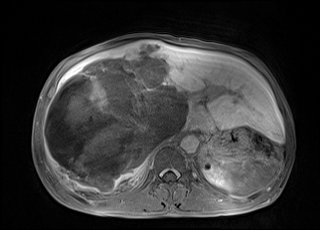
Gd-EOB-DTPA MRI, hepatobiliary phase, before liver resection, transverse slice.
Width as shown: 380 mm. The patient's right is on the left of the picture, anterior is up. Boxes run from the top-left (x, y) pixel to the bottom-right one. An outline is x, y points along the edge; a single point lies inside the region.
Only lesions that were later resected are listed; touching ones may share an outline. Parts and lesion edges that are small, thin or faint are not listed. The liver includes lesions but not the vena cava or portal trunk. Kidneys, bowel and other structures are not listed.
Liver: outline 138,41 156,41 184,48 217,51 244,60 266,80 272,98 282,114 285,140 278,143 249,124 229,127 218,127 215,124 211,130 204,132 197,128 186,129 164,141 131,179 112,192 102,193 66,185 52,167 46,153 43,140 46,107 63,76 81,60. The spleen occupies outline 250,158 260,160 265,165 274,163 279,166 279,170 270,180 255,189 254,191 243,194 238,193 229,185 224,177 223,166 227,163 233,162 241,163. Focal liver lesion: outline 141,42 156,44 160,48 149,56 163,57 170,65 162,83 187,91 186,123 132,172 122,173 112,191 99,191 58,168 45,141 47,110 63,81 85,64 123,55 136,60, longest diameter 190 mm here, hypointense to the surrounding liver.